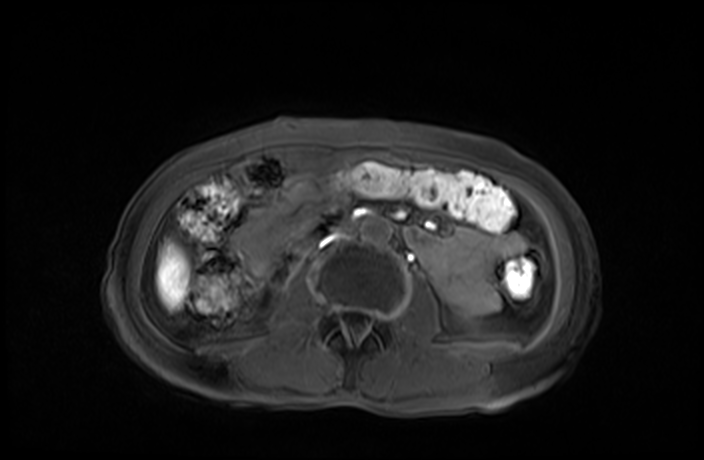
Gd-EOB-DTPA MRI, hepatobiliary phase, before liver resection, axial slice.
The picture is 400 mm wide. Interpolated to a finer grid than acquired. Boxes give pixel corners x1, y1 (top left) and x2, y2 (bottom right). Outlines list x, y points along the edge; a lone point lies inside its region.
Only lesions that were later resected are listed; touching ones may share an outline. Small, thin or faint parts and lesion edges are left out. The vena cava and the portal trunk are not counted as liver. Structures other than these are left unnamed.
The liver occupies x1=156 y1=242 x2=189 y2=309. The right paraspinal muscle group (erector spinae) lies at (314, 370). The left paraspinal muscle group (erector spinae) is seen at (387, 374).